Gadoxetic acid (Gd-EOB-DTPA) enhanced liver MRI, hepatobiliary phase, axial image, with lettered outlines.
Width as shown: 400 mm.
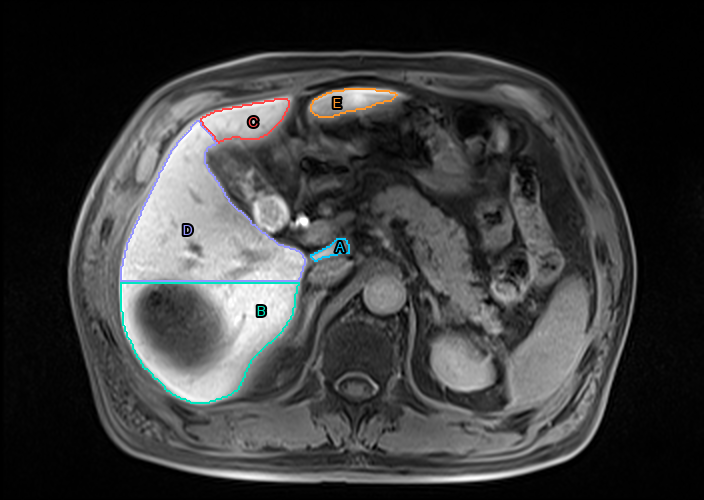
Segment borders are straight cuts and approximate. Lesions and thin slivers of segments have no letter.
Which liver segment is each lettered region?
A: S1
B: S6
C: S4
D: S5
E: S3